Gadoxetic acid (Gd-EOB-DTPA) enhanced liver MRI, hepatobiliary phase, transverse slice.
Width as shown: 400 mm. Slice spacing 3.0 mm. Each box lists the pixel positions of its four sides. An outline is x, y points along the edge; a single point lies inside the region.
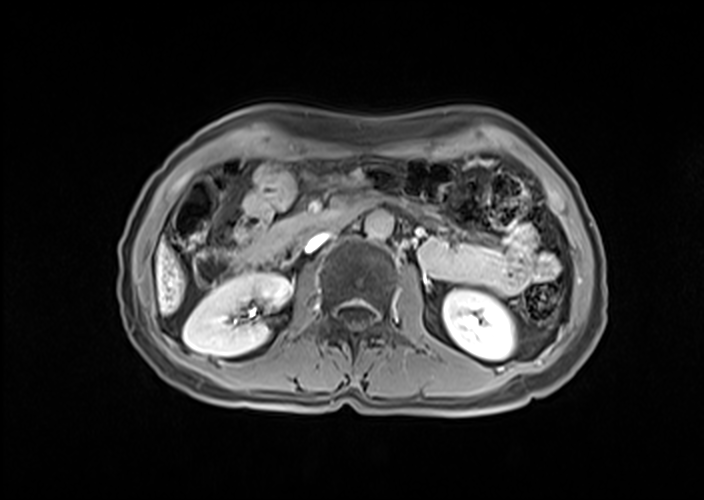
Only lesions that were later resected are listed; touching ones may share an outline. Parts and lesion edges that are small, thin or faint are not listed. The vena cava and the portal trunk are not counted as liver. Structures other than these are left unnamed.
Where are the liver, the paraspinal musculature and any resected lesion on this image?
The liver lies at outline (160, 244) (165, 244) (177, 256) (185, 272) (183, 297) (171, 313) (164, 313) (158, 301) (156, 256). The right paraspinal musculature is seen at outline (304, 344) (313, 344) (318, 350) (335, 350) (345, 356) (347, 373) (337, 391) (302, 391) (295, 383) (293, 389) (264, 389) (263, 385) (226, 379) (222, 373) (224, 366) (277, 360) (288, 350). The left paraspinal musculature occupies outline (398, 350) (428, 360) (483, 366) (493, 372) (493, 379) (483, 389) (469, 393) (428, 395) (424, 391) (419, 395) (372, 395) (368, 378) (360, 373) (360, 356) (368, 352).
No lesion that was later resected is cut by this slice.